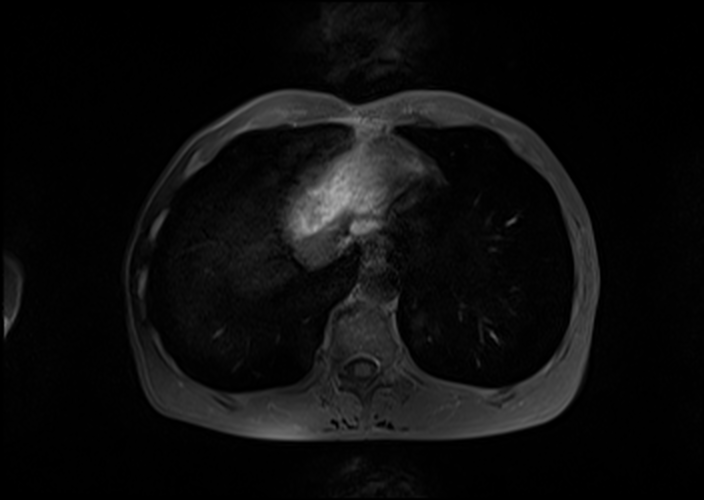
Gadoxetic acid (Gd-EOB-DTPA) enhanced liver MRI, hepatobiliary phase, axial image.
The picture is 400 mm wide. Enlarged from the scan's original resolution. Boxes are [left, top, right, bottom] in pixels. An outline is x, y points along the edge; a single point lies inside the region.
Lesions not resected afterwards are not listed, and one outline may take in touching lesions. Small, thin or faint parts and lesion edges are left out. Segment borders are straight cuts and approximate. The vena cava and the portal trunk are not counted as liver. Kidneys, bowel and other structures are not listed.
The liver is seen at outline 352,156 369,156 379,166 383,180 383,209 379,221 371,229 337,245 321,231 296,237 290,227 292,212.